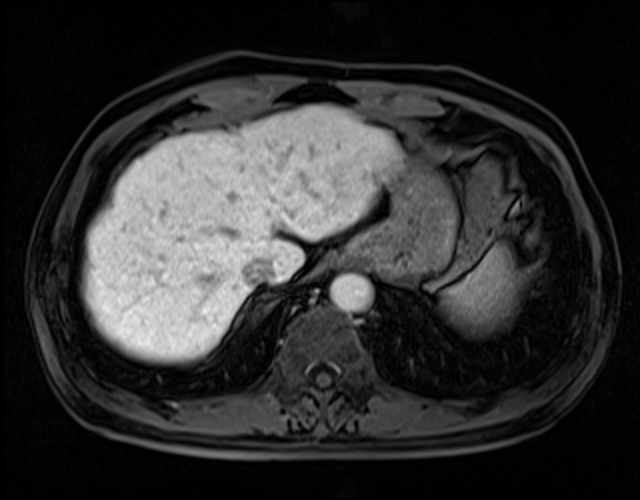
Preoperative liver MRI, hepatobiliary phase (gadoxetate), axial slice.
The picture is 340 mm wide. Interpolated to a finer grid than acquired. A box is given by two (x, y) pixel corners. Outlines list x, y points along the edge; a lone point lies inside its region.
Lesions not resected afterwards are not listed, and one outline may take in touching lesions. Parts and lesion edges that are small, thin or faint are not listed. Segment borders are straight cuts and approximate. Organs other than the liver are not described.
Segment I lies at (285, 257). Segment II: (326, 165). Segment IV: (228, 175). Segment VII lies at (174, 320). Segment VIII lies at (149, 233).
This slice passes through no resected lesion.